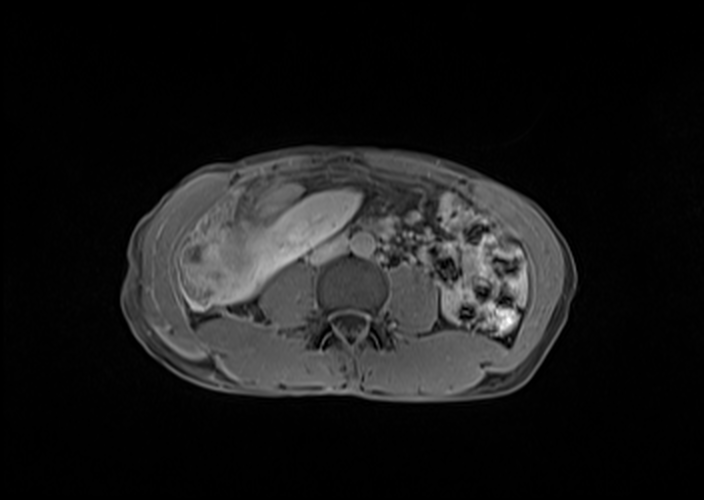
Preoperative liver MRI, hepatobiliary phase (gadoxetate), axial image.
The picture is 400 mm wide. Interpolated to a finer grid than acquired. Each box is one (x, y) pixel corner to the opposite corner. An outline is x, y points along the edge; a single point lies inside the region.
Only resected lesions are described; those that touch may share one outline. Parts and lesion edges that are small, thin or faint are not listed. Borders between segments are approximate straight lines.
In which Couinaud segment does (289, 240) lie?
Segment V (right anterior section, inferior).
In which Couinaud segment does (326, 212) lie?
Segment IV (left medial section).
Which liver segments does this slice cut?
Segments IV, V and VI.